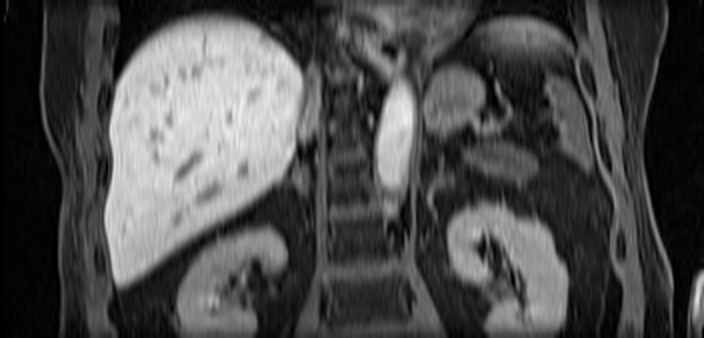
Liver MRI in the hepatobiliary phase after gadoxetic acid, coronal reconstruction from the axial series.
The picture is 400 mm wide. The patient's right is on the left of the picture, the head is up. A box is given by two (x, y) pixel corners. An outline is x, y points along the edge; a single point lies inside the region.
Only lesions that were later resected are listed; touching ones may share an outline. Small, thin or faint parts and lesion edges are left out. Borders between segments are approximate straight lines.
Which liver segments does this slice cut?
S5, S6 and S8.
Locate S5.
Outline (106, 222) (160, 222) (161, 225) (153, 226) (150, 231) (115, 231) (112, 237) (107, 237) and outline (112, 143) (287, 143) (286, 147) (273, 147) (271, 151) (290, 153) (291, 157) (267, 157) (260, 168) (169, 173) (166, 179) (138, 179) (136, 184) (113, 184) (110, 189) (114, 167).
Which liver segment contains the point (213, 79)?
S8.
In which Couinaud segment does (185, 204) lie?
S6.
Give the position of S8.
Outline (193, 16) (234, 16) (237, 21) (252, 21) (261, 37) (278, 42) (295, 59) (303, 75) (303, 109) (295, 142) (108, 141) (114, 91) (136, 48) (143, 42) (150, 42) (167, 26) (177, 26) (179, 21) (190, 21).